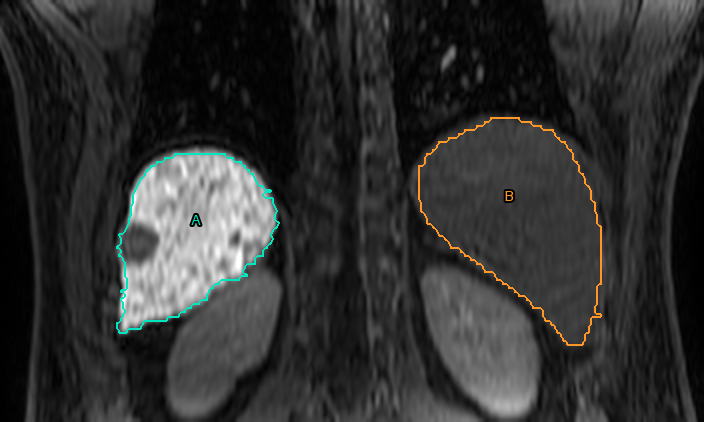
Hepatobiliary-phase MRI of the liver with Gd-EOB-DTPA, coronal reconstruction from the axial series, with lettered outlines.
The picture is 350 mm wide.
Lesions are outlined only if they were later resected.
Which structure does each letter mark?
A: liver
B: spleen